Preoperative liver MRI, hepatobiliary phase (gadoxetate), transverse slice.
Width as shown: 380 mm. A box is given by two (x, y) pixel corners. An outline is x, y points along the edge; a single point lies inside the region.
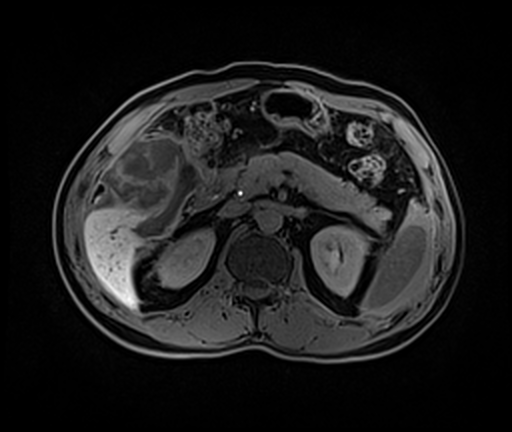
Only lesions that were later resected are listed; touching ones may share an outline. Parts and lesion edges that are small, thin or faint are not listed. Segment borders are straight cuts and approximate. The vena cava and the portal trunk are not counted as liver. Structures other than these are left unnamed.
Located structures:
- Liver: outline (154, 138) (175, 140) (181, 146) (185, 159) (197, 168) (199, 183) (197, 189) (185, 200) (175, 225) (163, 237) (158, 237) (147, 253) (133, 260) (131, 287) (137, 298) (137, 311) (128, 311) (110, 295) (98, 277) (88, 257) (84, 226) (90, 212) (103, 210) (110, 203) (112, 192) (100, 185) (108, 166) (136, 140)
- Spleen: outline (412, 224) (419, 224) (423, 230) (423, 249) (413, 277) (403, 293) (389, 305) (384, 303) (379, 307) (370, 307) (366, 298) (380, 269) (382, 258) (394, 247) (402, 230)
- Right paraspinal muscle group: (146, 298)-(251, 345)
- Left paraspinal muscle group: (264, 310)-(367, 347)
- Hepatic lesion: (100, 140)-(179, 217); lying in Couinaud segment V; 66 mm across on this slice